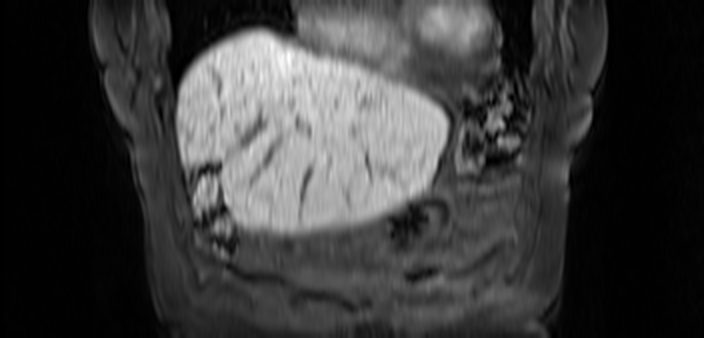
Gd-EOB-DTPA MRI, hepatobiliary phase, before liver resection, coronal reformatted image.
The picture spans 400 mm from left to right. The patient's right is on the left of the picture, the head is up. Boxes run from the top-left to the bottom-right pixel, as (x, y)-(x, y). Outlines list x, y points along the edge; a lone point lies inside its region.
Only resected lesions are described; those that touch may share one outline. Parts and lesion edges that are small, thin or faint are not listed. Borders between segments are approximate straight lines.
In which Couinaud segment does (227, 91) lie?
Segment 4.
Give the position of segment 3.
Outline (269, 111) (440, 111) (447, 130) (429, 188) (393, 205) (384, 216) (349, 221) (346, 226) (319, 226) (316, 231) (277, 231) (274, 226) (243, 226) (235, 221) (220, 178) (226, 159) (250, 146) (262, 130) (260, 117).
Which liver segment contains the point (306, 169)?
Segment 3.
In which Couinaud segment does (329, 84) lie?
Segment 2.
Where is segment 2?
Outline (310, 53) (315, 58) (340, 58) (343, 63) (360, 63) (363, 69) (370, 69) (373, 74) (386, 74) (389, 79) (396, 79) (399, 85) (409, 85) (419, 95) (426, 95) (437, 110) (274, 110) (297, 84) (302, 83).
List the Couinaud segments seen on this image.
Segments 2, 3 and 4.